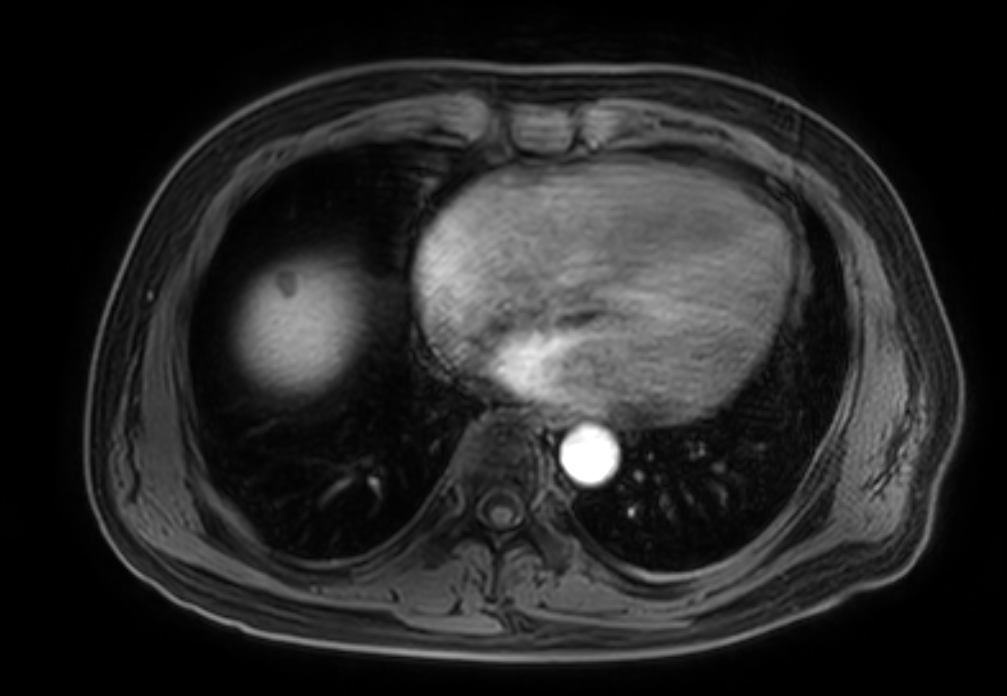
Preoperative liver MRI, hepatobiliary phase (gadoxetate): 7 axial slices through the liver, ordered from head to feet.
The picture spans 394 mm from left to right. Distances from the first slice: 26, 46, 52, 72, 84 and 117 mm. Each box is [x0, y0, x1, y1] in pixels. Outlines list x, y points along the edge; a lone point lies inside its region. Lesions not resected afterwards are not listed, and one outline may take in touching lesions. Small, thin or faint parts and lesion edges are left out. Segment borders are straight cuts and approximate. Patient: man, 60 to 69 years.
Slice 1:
Shows segments 4 and 8.
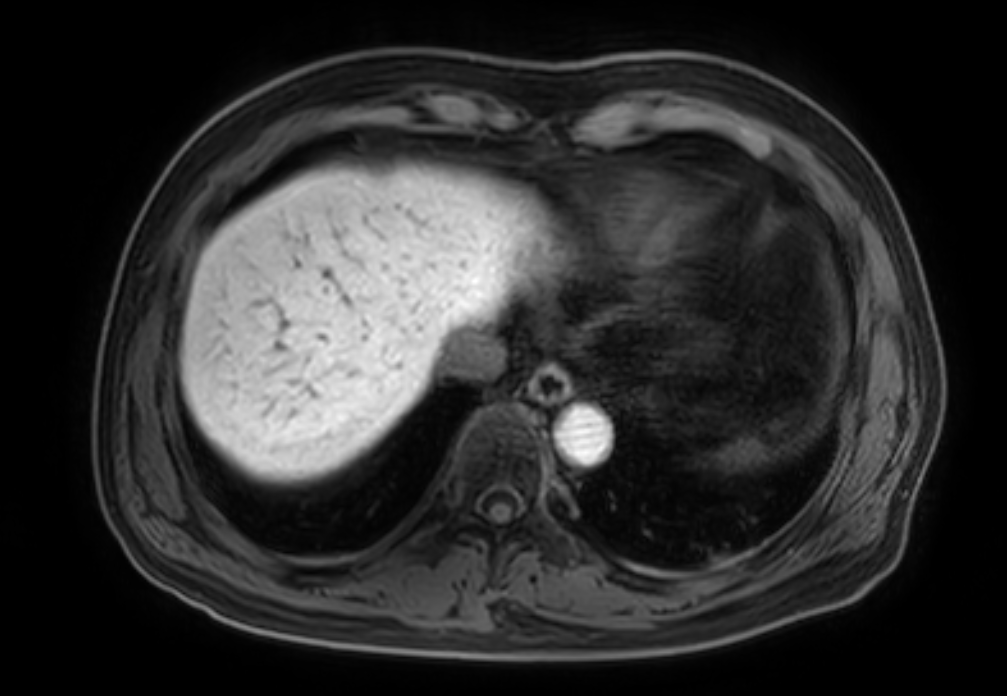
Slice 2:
Shows segments 2, 4, 7 and 8.
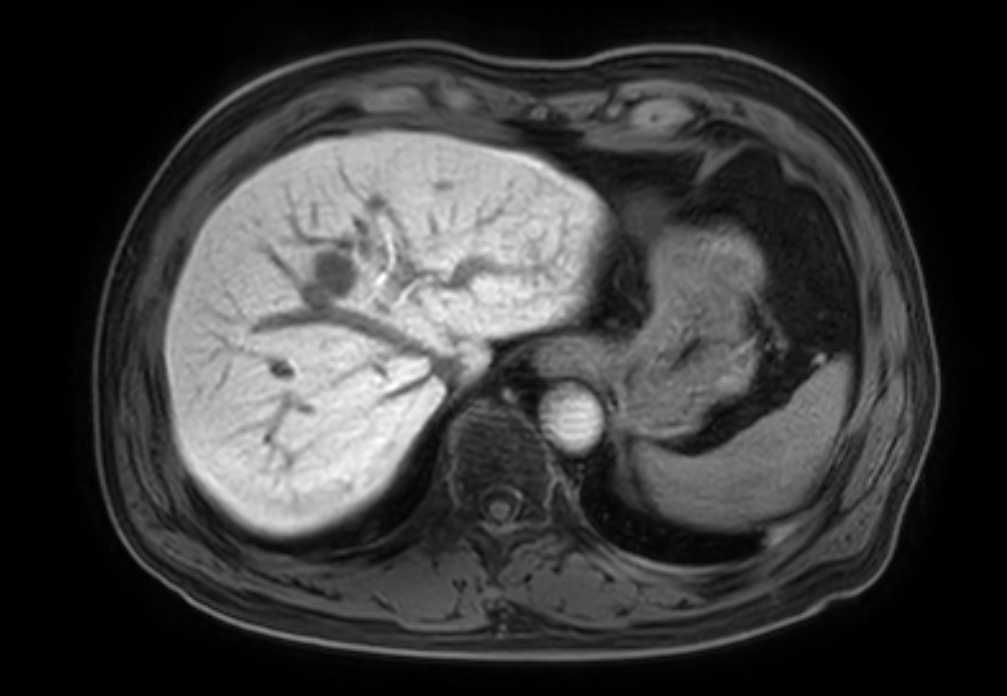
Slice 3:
Shows segments 1, 2, 4, 7 and 8. Focal liver lesion at [314, 251, 356, 298], lying in segment 4, longest diameter 21 mm here, darker than the surrounding parenchyma.
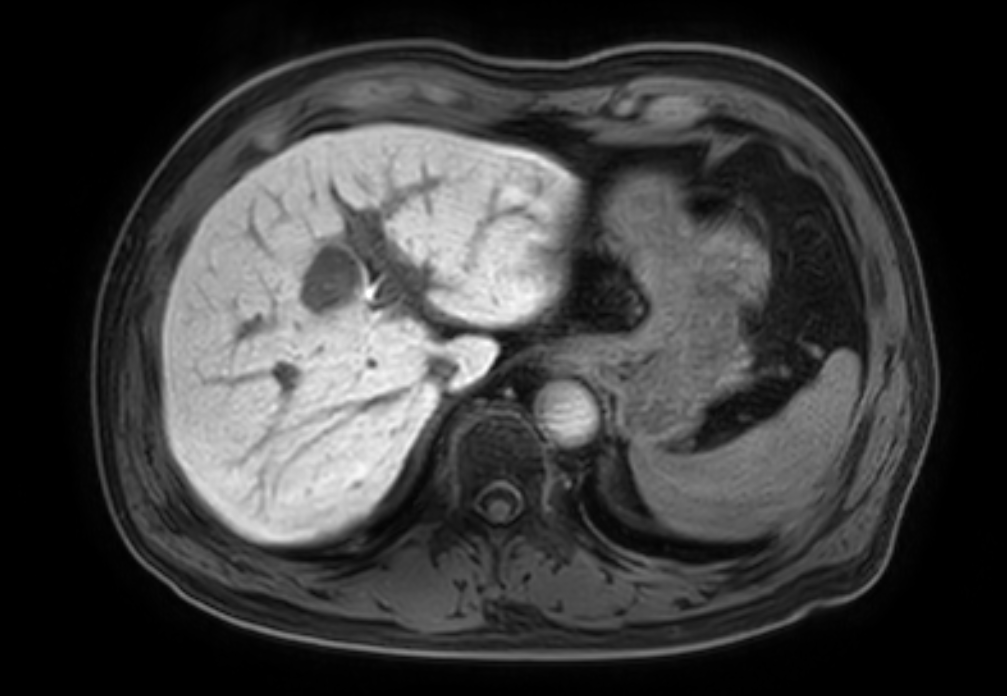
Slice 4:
Shows segments 1, 3, 4, 7 and 8. Focal liver lesion at [301, 242, 362, 313], located in segment 4, longest diameter 30 mm here, hypointense relative to the liver.
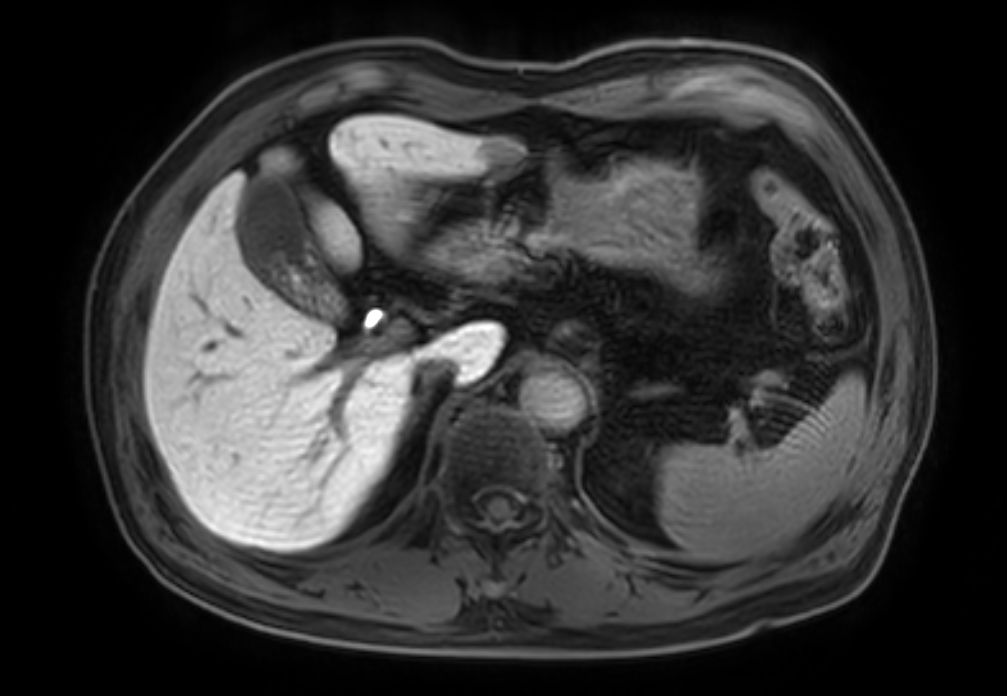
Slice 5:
Shows segments 1, 3, 4, 5 and 6.
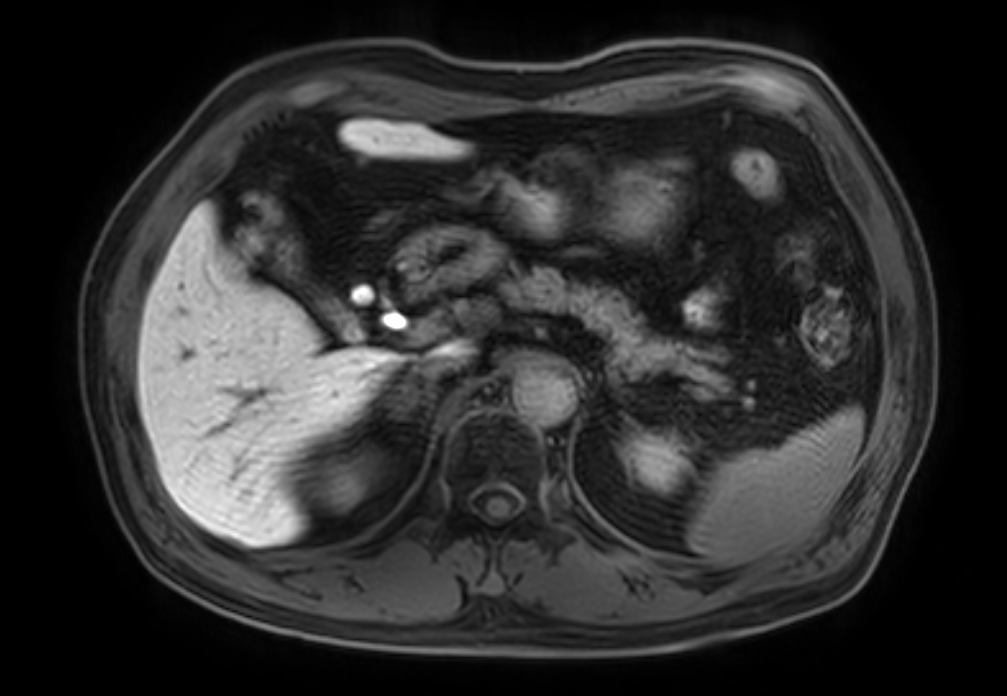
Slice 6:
Shows segments 1, 3, 4, 5 and 6.
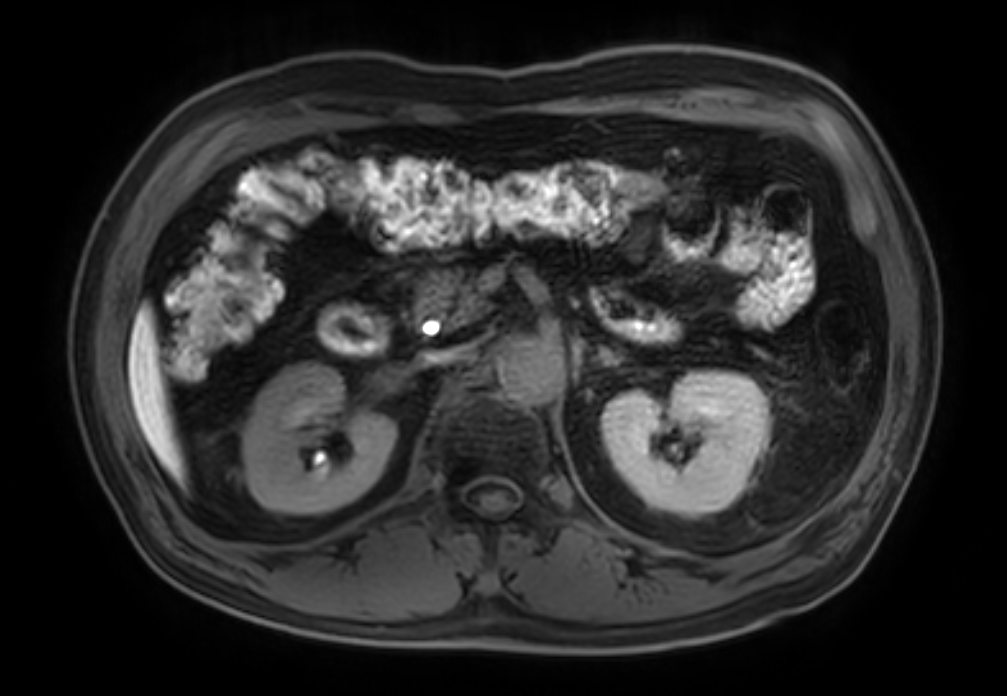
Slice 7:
Shows the liver.
Overall: focal liver lesion in segment 4, up to 30 mm across; later resected. Pathology after resection: hepatocellular carcinoma with intrahepatic cholangiocarcinoma. Pathology of the surrounding liver: fibrosis or cirrhosis.